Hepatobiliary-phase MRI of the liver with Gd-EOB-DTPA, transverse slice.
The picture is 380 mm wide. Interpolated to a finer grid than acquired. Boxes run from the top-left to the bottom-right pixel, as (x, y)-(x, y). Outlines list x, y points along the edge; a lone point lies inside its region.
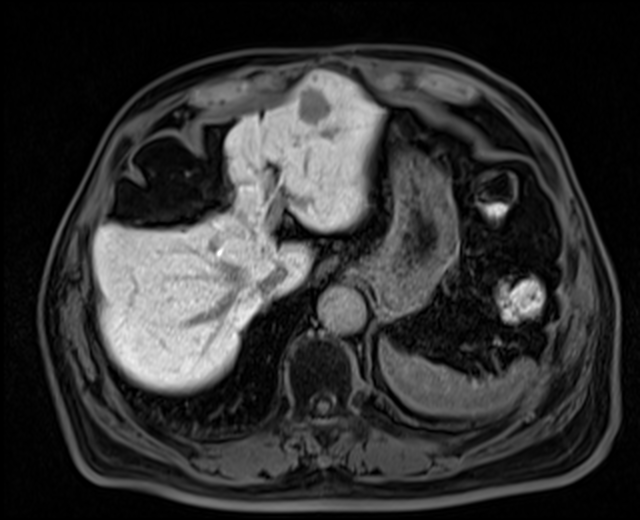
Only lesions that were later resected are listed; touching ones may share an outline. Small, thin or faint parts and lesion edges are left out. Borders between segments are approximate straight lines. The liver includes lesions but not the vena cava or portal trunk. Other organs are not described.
{"liver": "outline (310, 70) (349, 76) (389, 112) (367, 170) (359, 223) (345, 235) (310, 231) (286, 209) (282, 170) (268, 163) (263, 193) (275, 267) (259, 282) (263, 301) (239, 334) (231, 367) (217, 381) (185, 391) (134, 381) (100, 335) (94, 232) (102, 224) (165, 232) (227, 216) (234, 188) (224, 136) (240, 118) (275, 110) and box (276, 242)-(311, 295)", "spleen": "outline (382, 338) (392, 350) (403, 352) (408, 358) (419, 356) (434, 366) (451, 366) (470, 384) (491, 382) (505, 374) (520, 358) (533, 364) (535, 377) (525, 393) (497, 417) (422, 413) (402, 401) (390, 385) (382, 369)", "focal liver lesion": "(296, 86)-(331, 125); lying in segment II; measuring 24 mm on this slice; darker than the surrounding parenchyma"}